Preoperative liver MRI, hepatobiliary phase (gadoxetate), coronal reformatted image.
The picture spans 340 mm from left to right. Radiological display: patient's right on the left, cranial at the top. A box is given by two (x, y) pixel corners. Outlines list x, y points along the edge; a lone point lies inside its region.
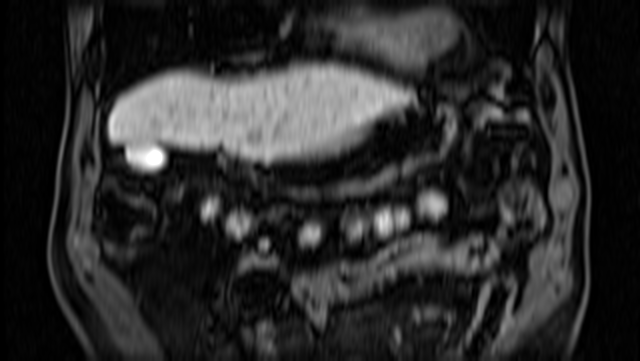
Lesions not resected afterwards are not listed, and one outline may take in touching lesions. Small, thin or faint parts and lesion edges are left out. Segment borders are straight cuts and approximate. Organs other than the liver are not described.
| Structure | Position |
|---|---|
| segment II (left lateral section, superior) | outline (299, 62) (372, 68) (395, 85) (410, 85) (417, 100) (412, 106) (393, 106) (390, 112) (369, 117) (360, 129) (339, 134) (336, 140) (228, 140) (229, 135) (254, 130) (282, 105) (282, 91) (292, 88) (292, 68) |
| segment III (left lateral section, inferior) | (224, 141)-(331, 163) |
| segment IV (left medial section) | outline (163, 68) (192, 68) (215, 79) (291, 68) (291, 88) (281, 91) (281, 105) (262, 123) (229, 134) (223, 146) (175, 146) (172, 140) (115, 146) (108, 119) (118, 97) |